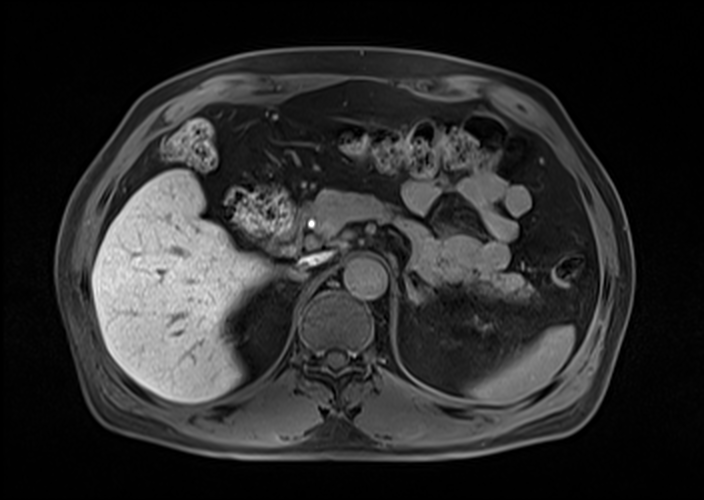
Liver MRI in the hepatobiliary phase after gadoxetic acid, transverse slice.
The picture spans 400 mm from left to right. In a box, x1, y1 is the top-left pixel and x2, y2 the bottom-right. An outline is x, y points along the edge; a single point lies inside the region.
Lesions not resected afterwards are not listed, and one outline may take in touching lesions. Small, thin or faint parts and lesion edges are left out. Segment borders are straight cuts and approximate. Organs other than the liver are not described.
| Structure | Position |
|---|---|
| segment V (right anterior section, inferior) | outline 166,170 189,170 195,176 205,196 201,219 219,226 238,252 267,262 271,266 271,277 267,281 251,287 92,287 92,270 112,222 144,182 |
| segment VI (right posterior section, inferior) | outline 92,288 241,288 241,295 219,326 221,337 237,364 239,381 229,391 201,403 172,403 148,391 116,365 116,360 102,343 |
No lesion that was later resected is cut by this slice.